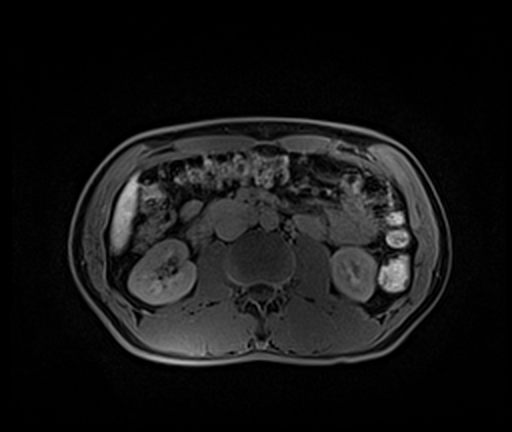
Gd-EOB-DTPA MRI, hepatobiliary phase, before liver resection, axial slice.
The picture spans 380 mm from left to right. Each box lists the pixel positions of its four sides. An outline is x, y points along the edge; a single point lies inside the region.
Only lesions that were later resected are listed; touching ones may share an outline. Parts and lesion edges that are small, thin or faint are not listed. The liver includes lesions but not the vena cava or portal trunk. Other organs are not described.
Findings:
- Liver: left=112, top=178, right=135, bottom=247
- Right paraspinal musculature: left=140, top=302, right=257, bottom=353
- Left paraspinal musculature: left=266, top=300, right=379, bottom=353
This slice passes through no resected lesion.